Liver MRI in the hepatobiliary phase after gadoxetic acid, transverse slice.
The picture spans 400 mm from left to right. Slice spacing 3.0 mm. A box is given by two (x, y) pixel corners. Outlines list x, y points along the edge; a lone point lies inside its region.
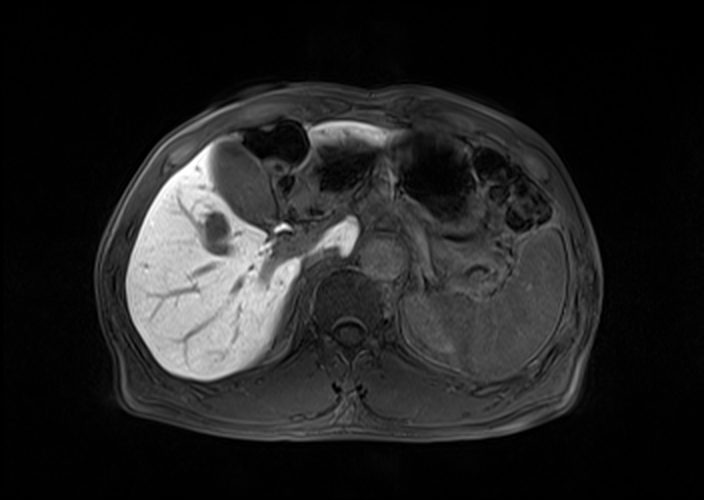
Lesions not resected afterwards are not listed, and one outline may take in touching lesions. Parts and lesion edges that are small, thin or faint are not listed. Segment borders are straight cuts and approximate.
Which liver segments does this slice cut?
S1, S3, S4, S5 and S7.
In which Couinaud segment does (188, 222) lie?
S5.
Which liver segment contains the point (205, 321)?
S7.
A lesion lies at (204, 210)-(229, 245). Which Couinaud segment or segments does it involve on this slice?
S5.